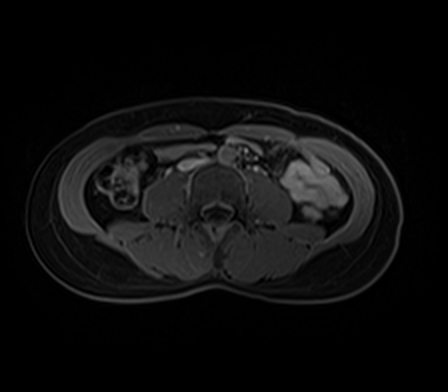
Gadoxetic acid (Gd-EOB-DTPA) enhanced liver MRI, hepatobiliary phase, axial image.
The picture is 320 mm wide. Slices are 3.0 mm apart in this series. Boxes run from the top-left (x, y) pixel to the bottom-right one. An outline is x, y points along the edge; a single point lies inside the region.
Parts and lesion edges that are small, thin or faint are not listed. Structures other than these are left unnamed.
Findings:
- Right paraspinal muscle group (erector spinae): (122, 230) to (209, 279)
- Left paraspinal muscle group (erector spinae): (224, 234) to (305, 279)